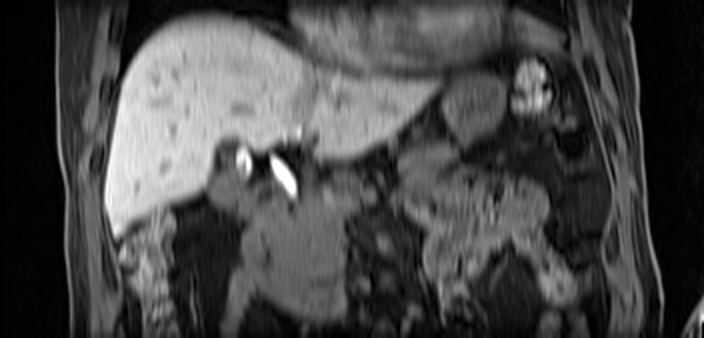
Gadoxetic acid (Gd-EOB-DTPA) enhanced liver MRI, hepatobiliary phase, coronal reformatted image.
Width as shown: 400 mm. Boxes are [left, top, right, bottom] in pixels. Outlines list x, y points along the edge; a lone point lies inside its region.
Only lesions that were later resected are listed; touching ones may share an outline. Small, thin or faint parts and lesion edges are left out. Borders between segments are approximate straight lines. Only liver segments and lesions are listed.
Segment 2 is seen at (353, 107). Segment 3 lies at (326, 147). Segment 4 lies at (274, 93). Segment 5: (141, 177). Segment 8 lies at (162, 100).
This slice passes through no resected lesion.